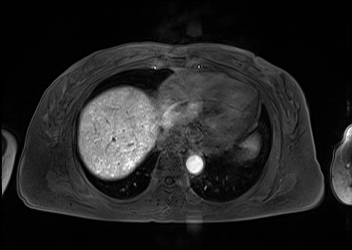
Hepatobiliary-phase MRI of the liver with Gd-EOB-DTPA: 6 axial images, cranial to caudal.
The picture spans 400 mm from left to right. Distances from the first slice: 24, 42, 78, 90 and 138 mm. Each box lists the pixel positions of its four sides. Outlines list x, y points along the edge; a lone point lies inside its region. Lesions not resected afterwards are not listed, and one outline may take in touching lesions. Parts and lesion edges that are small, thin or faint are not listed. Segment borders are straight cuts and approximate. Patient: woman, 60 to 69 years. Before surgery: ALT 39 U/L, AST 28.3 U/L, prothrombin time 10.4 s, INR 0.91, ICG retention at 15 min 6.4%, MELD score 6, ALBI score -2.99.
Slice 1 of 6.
Shows segments IV, VII and VIII.
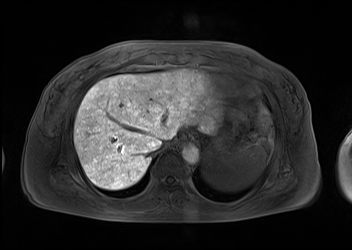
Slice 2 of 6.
Shows segments I, II, IV, VII and VIII.
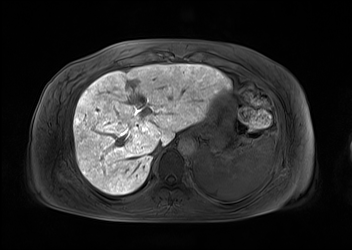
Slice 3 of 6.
Shows segments I, II, IV, VII and VIII.
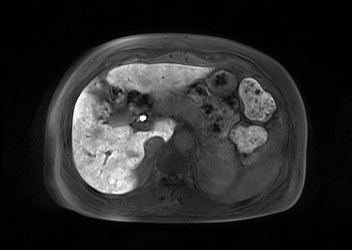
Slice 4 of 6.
Shows segments I, III, IV, V and VI. Focal liver lesion at left=128, top=148, right=138, bottom=157, in segment VI, longest diameter 13 mm here, hypointense to the surrounding liver.
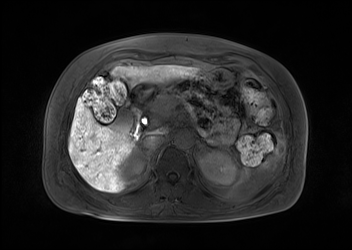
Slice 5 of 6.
Shows segments I, III, V and VI.
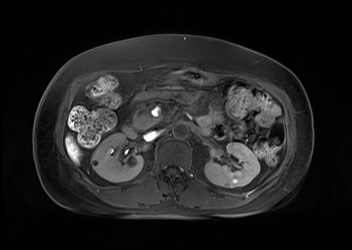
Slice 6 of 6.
Shows the liver.
Impression: focal liver lesion in segment VI, up to 14 mm across; later resected. Pathology after resection: hepatic metastasis.
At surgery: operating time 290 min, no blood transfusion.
No post-hepatectomy liver failure of grade B or C was recorded.